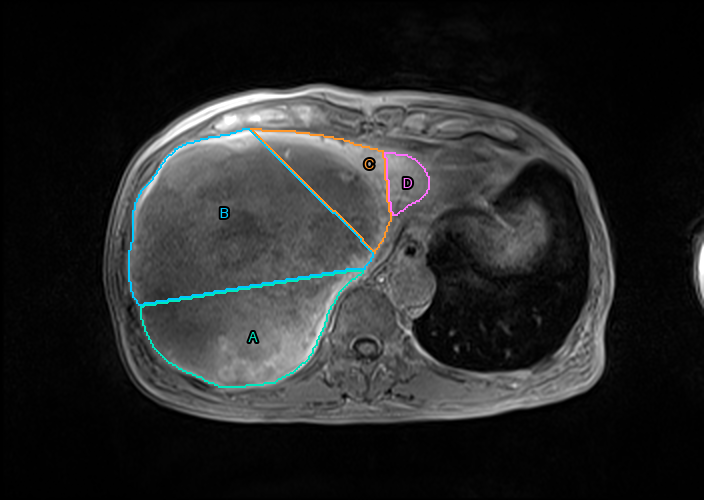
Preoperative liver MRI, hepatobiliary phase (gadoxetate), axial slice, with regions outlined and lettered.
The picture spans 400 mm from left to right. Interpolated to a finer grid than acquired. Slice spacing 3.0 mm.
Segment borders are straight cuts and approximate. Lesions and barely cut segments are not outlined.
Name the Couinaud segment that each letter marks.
A: Couinaud segment VII
B: Couinaud segment VIII
C: Couinaud segment IV
D: Couinaud segment II